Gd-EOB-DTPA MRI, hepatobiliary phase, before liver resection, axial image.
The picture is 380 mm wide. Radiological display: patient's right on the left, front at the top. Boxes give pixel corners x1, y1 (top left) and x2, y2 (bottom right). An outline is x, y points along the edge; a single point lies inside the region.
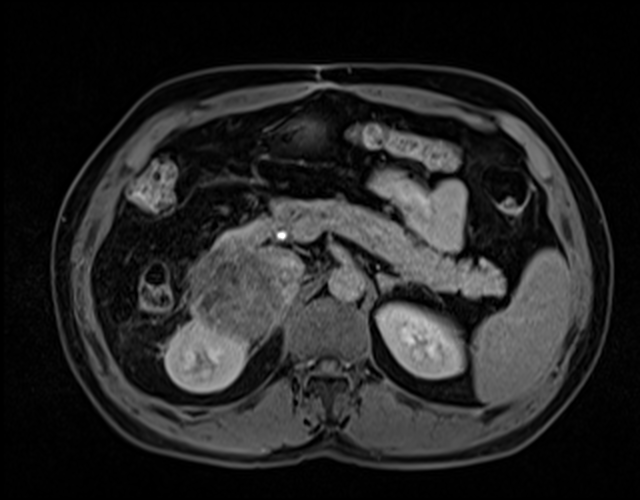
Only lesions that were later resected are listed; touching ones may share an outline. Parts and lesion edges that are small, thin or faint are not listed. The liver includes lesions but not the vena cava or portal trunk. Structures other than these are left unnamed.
The spleen occupies x1=476 y1=254 x2=571 y2=401. The right paraspinal muscle group is seen at outline 284,382 289,382 292,406 304,396 313,396 323,412 323,421 318,421 309,430 311,437 303,443 295,447 282,443 269,453 236,453 206,447 184,433 186,426 235,418 257,408. The left paraspinal muscle group lies at x1=334 y1=384 x2=483 y2=455. Focal liver lesion: x1=184 y1=236 x2=295 y2=341, longest diameter 68 mm here.